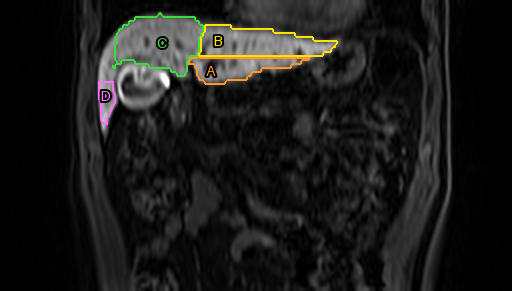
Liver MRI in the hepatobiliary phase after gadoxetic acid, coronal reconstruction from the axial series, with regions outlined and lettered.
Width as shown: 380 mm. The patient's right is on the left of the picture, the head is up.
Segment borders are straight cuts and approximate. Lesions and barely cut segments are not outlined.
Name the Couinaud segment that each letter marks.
A: segment III (left lateral section, inferior)
B: segment II (left lateral section, superior)
C: segment IV (left medial section)
D: segment V (right anterior section, inferior)